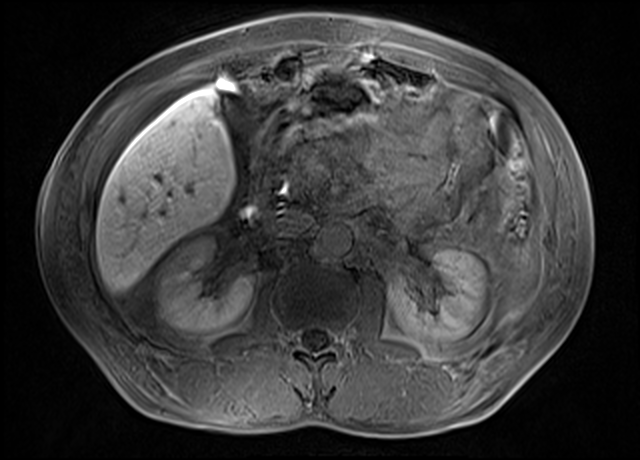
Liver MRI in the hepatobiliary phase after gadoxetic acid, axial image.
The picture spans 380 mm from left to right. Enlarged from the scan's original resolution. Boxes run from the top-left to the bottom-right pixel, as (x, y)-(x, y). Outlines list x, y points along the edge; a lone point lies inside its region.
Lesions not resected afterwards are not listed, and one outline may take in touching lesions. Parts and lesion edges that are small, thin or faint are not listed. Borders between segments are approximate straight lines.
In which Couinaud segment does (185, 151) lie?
Segment V.
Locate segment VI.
Outline (108, 180) (160, 194) (189, 196) (221, 209) (211, 221) (172, 241) (131, 285) (112, 289) (102, 277) (96, 247) (98, 210).
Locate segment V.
Outline (200, 90) (211, 90) (215, 94) (213, 115) (225, 130) (233, 162) (233, 187) (223, 207) (189, 195) (160, 193) (110, 179) (126, 148) (158, 116) (178, 100).
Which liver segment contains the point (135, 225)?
Segment VI.
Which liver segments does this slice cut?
Segments V and VI.